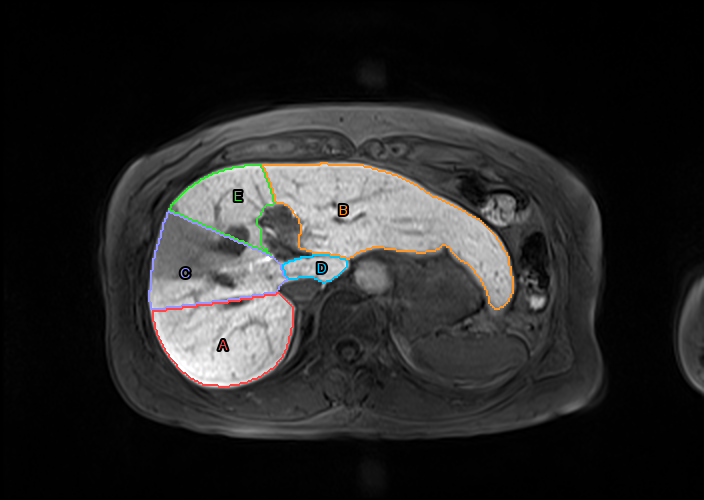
Liver MRI in the hepatobiliary phase after gadoxetic acid, transverse slice, with lettered outlines.
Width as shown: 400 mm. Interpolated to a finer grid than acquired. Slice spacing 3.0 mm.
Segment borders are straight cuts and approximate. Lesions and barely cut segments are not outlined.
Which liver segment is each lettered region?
A: segment VII
B: segment II
C: segment VIII
D: segment I
E: segment IV